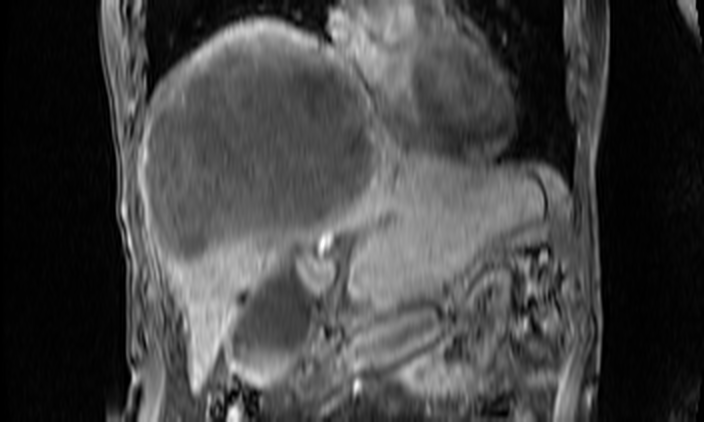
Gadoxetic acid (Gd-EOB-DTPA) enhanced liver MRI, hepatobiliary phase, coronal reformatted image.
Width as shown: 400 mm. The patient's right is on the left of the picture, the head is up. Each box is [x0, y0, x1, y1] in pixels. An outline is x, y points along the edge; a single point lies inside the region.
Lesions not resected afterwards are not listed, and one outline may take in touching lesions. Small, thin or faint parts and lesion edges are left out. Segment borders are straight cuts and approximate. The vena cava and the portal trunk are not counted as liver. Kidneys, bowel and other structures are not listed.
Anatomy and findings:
- Liver: outline 251,16 280,16 326,42 363,85 383,135 401,153 424,153 479,174 512,169 535,180 545,204 534,226 501,231 446,289 388,310 346,299 352,249 370,231 279,252 229,323 207,383 191,389 186,302 146,241 138,154 164,75 221,26 and point (316, 274)
- Liver lesion: [144, 26, 379, 263]; lying in Couinaud segment VIII with extension into Couinaud segment IV; longest diameter 152 mm here; hypointense to the surrounding liver